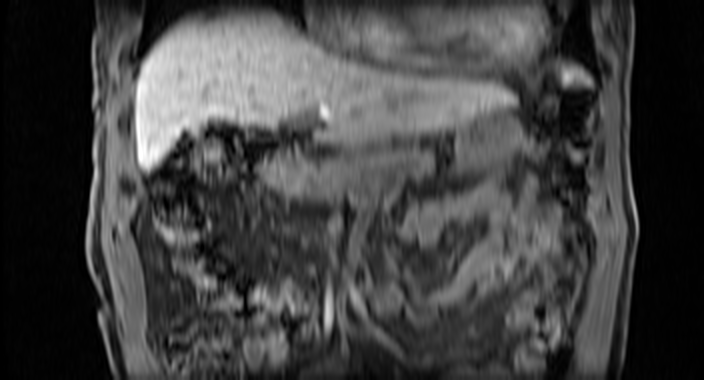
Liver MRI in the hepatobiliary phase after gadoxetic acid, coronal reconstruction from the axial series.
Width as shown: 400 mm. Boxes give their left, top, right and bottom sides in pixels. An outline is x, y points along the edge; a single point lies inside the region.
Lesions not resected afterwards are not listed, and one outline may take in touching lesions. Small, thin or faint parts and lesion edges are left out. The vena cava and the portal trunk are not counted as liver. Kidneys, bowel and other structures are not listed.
The liver is seen at outline (207, 5) (279, 11) (293, 32) (319, 53) (342, 58) (347, 69) (474, 74) (504, 84) (519, 104) (473, 115) (442, 131) (383, 136) (381, 141) (316, 141) (312, 120) (201, 120) (198, 126) (183, 126) (153, 172) (145, 173) (138, 167) (134, 130) (138, 69) (167, 26).
No resected lesion lies on this slice.